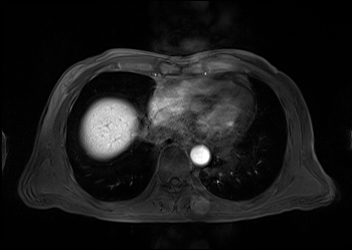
Gd-EOB-DTPA MRI, hepatobiliary phase, before liver resection: 6 axial slices through the liver, ordered from head to feet.
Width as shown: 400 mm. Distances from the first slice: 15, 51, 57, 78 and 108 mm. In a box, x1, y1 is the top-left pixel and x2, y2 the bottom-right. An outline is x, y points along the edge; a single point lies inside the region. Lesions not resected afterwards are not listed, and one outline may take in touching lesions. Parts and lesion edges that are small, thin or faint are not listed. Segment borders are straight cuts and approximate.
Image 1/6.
Cuts S4, S7 and S8.
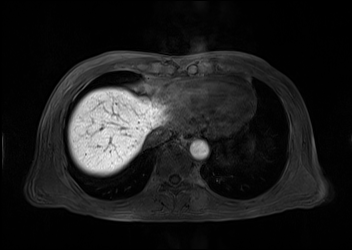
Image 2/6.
Cuts S2, S4, S7 and S8.
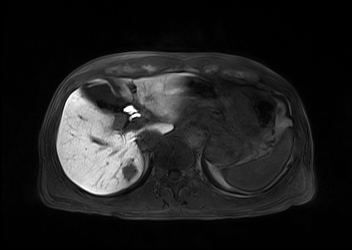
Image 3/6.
Cuts S1, S3, S4, S7 and S8.
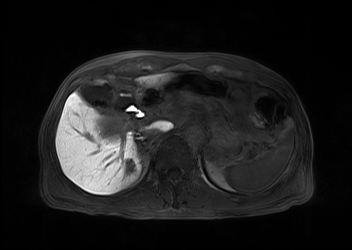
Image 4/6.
Cuts S1, S3, S5 and S6. Hepatic lesion at x1=96 y1=112 x2=130 y2=138, located in S5, 41 mm across on this slice, hypointense to the surrounding liver.
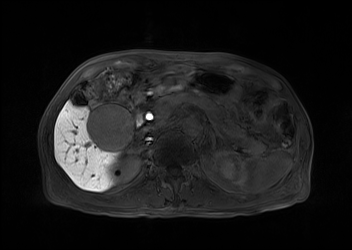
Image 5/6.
Cuts S5 and S6. Hepatic lesion at x1=86 y1=104 x2=134 y2=153, lying in S5, extending into S6, longest diameter 60 mm here, hypointense relative to the liver.
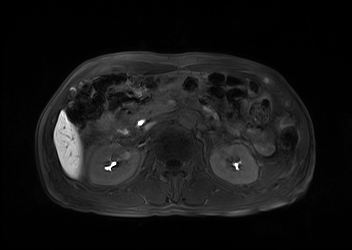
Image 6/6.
Cuts the liver.
Overall: hepatic lesion in S5 with extension into S6, up to 60 mm across; later resected. Pathology result on record: hepatocellular carcinoma.